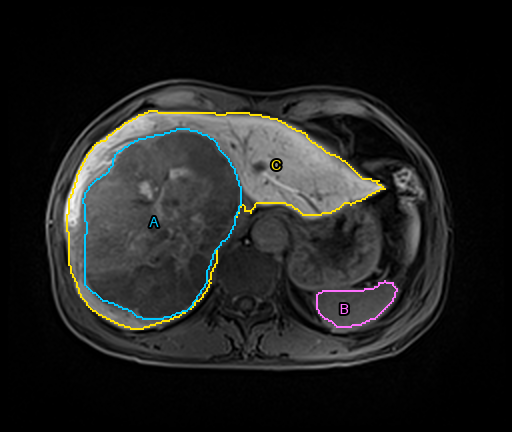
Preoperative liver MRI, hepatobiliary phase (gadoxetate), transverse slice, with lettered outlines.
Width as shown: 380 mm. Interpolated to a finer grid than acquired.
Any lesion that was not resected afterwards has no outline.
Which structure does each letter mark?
A: focal liver lesion (later resected)
B: spleen
C: liver